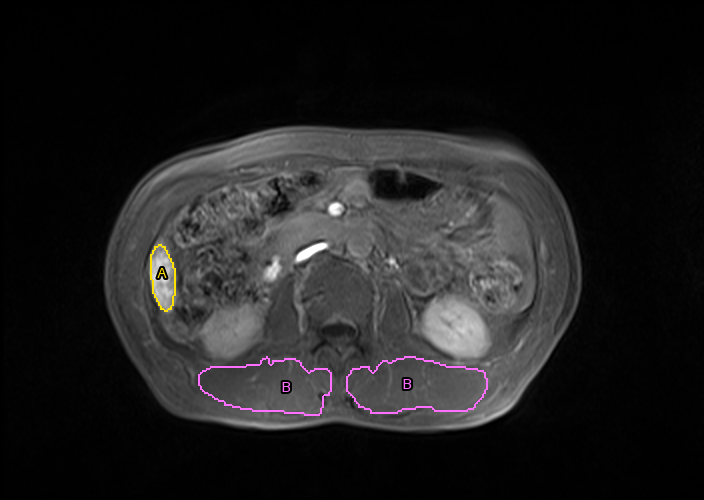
Gd-EOB-DTPA MRI, hepatobiliary phase, before liver resection, axial image, with lettered outlines.
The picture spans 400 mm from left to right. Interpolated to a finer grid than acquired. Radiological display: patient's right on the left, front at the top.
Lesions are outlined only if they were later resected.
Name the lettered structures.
A: liver
B: paraspinal muscle group (erector spinae)